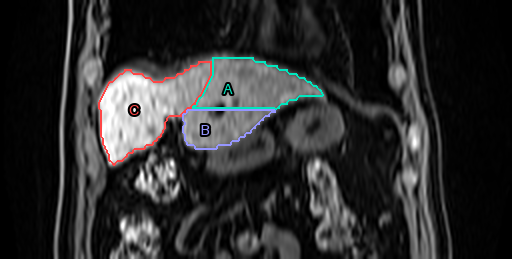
Hepatobiliary-phase MRI of the liver with Gd-EOB-DTPA, coronal reformat, with lettered outlines.
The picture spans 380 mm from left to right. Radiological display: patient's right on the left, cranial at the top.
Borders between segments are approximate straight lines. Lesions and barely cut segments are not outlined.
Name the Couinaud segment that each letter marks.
A: Couinaud segment II
B: Couinaud segment III
C: Couinaud segment IV